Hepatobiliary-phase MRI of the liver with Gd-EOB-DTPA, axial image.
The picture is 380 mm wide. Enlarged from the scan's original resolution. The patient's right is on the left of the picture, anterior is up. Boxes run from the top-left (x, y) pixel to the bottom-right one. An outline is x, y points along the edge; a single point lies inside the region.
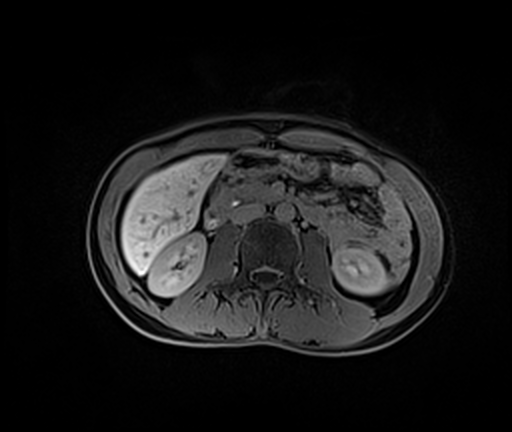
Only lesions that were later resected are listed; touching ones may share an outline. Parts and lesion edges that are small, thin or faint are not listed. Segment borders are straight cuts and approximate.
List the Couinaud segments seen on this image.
Segments 5 and 6.
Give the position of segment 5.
Outline 198,156 221,156 223,163 207,184 197,213 149,219 124,219 132,196 146,178.
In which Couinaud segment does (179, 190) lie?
Segment 5.
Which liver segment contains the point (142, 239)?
Segment 6.